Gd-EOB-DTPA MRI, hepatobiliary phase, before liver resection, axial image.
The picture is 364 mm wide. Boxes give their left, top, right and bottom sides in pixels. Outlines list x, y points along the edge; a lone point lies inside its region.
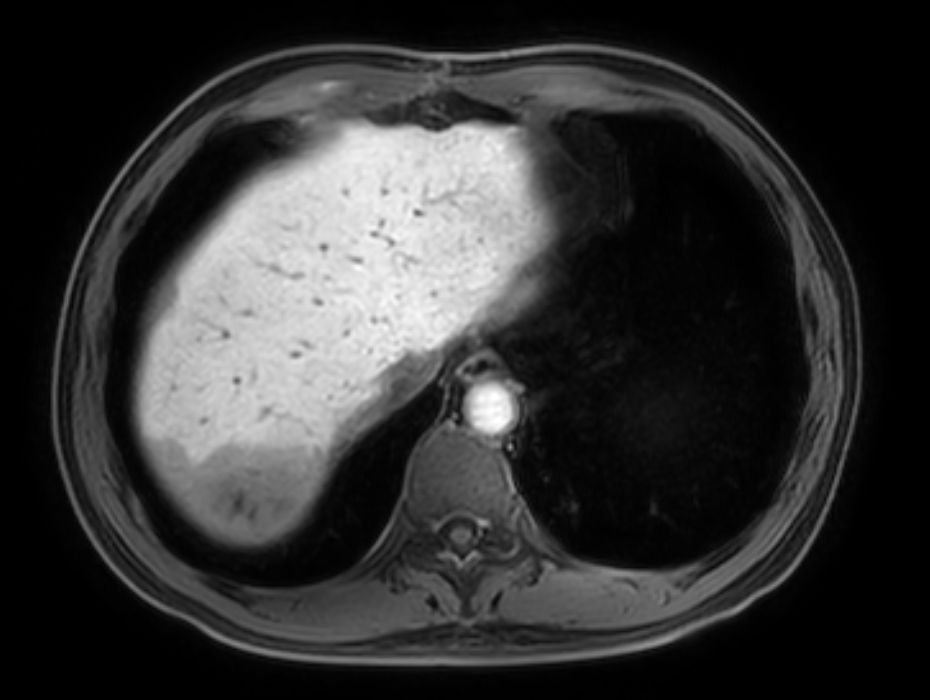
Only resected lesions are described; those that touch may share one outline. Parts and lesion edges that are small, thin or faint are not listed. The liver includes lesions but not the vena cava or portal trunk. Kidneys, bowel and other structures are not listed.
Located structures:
- Liver: left=134, top=121, right=552, bottom=542
No lesion that was later resected is cut by this slice.